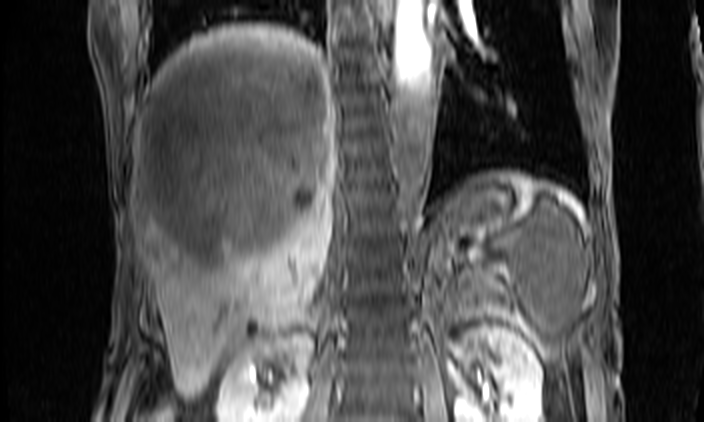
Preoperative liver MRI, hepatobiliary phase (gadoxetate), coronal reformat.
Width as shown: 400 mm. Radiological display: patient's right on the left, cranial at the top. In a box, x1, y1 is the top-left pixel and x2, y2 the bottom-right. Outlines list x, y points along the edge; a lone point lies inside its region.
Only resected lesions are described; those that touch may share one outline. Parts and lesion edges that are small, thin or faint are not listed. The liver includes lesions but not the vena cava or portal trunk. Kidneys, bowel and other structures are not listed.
The liver occupies x1=130 y1=21 x2=337 y2=395. The spleen occupies outline 543,200 565,207 585,259 585,283 571,317 569,336 559,349 560,358 546,357 550,349 540,341 536,323 518,294 514,265 492,246 503,232 534,222 534,212. Lesion: x1=134 y1=32 x2=331 y2=284, measuring 159 mm on this slice, hypointense relative to the liver.